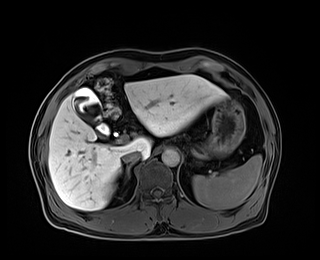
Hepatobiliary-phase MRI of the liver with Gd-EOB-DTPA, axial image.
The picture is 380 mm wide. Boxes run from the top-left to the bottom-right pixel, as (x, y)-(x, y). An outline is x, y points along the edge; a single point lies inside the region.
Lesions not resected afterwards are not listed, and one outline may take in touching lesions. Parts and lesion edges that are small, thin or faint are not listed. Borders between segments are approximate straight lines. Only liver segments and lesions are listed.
{"segment I (caudate lobe)": "(124, 138)-(151, 160)", "segment III (left lateral section, inferior)": "(124, 74)-(228, 136)", "segment V (right anterior section, inferior)": "outline (63, 103) (71, 107) (74, 112) (94, 131) (96, 139) (92, 143) (94, 145) (123, 147) (124, 152) (122, 156) (116, 157) (49, 151) (52, 123)", "segment VI (right posterior section, inferior)": "(48, 152)-(121, 210)"}
No lesion that was later resected is cut by this slice.